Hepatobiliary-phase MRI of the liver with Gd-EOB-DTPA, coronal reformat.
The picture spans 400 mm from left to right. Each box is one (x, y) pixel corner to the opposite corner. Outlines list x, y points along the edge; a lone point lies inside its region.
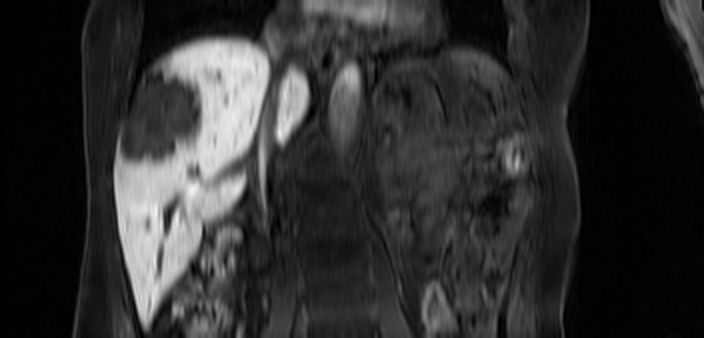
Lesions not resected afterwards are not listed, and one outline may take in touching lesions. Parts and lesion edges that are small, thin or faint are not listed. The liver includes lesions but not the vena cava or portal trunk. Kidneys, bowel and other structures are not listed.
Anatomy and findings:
- Liver: outline 195,37 242,37 253,48 263,48 269,64 267,93 251,146 233,165 245,175 241,194 220,221 201,223 201,241 193,257 161,297 143,332 118,230 114,194 118,128 122,107 132,104 146,70 172,48 180,48 and outline 287,69 303,70 309,98 303,120 299,122 299,125 282,146 282,143 274,135 274,122 278,114 278,101
- Hepatic lesion: outline 153,63 162,63 167,74 195,80 201,101 201,125 197,128 199,141 176,142 168,163 151,163 148,157 142,163 123,163 120,138 124,117 128,107 136,104 146,70; 62 mm across on this slice; hypointense relative to the liver